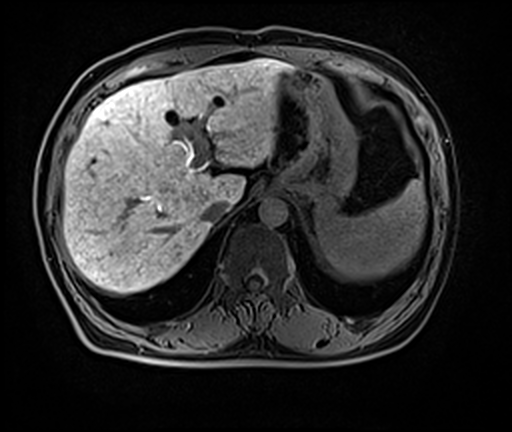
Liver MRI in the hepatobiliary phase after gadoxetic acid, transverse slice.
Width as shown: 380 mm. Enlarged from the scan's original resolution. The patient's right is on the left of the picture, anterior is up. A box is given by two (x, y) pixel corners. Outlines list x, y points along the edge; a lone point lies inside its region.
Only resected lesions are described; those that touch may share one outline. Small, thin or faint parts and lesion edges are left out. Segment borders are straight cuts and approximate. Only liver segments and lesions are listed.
S1: outline (224, 172) (241, 174) (245, 178) (243, 195) (233, 205) (225, 201) (216, 201) (208, 205) (200, 191) (200, 180) (204, 174) (217, 176). S3 occupies outline (258, 58) (277, 60) (289, 66) (275, 80) (273, 145) (271, 151) (255, 165) (230, 165) (218, 157) (218, 146) (208, 129) (206, 118) (190, 115) (176, 74) (206, 66) (239, 64). S4 lies at outline (172, 76) (177, 78) (189, 117) (168, 111) (165, 119) (171, 126) (173, 139) (183, 142) (191, 150) (189, 167) (203, 174) (199, 189) (80, 137) (90, 114) (106, 98) (128, 86). S7 lies at outline (192, 218) (201, 218) (209, 222) (209, 231) (203, 241) (175, 273) (139, 291) (122, 293) (100, 287) (84, 275) (68, 247) (130, 232) (155, 230). S8 lies at outline (78, 138) (109, 150) (134, 164) (157, 170) (174, 180) (197, 188) (207, 207) (201, 217) (184, 219) (155, 229) (130, 231) (97, 241) (68, 245) (64, 235) (64, 172) (68, 156).